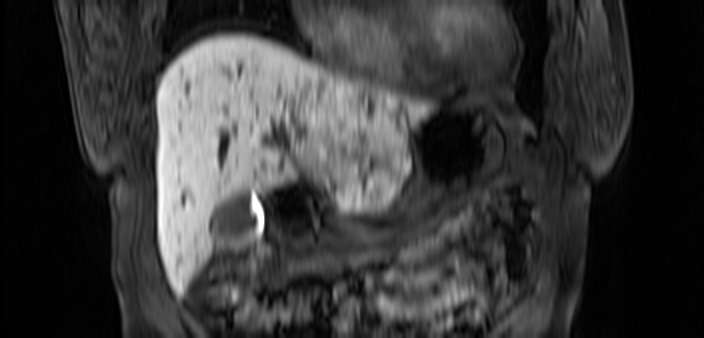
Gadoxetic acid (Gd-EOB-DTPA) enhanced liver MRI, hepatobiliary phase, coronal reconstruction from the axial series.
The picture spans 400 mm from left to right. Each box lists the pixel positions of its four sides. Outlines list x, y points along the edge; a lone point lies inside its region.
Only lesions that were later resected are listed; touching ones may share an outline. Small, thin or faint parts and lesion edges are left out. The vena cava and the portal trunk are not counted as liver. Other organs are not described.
{"liver": "outline (215, 32) (276, 37) (321, 69) (393, 85) (435, 109) (411, 128) (407, 141) (413, 167) (388, 210) (337, 210) (310, 173) (299, 173) (286, 184) (229, 184) (229, 194) (213, 202) (207, 223) (211, 257) (176, 299) (158, 241) (156, 96) (164, 70) (182, 48)", "focal liver lesion": "left=284, top=79, right=429, bottom=210; longest diameter 86 mm here"}